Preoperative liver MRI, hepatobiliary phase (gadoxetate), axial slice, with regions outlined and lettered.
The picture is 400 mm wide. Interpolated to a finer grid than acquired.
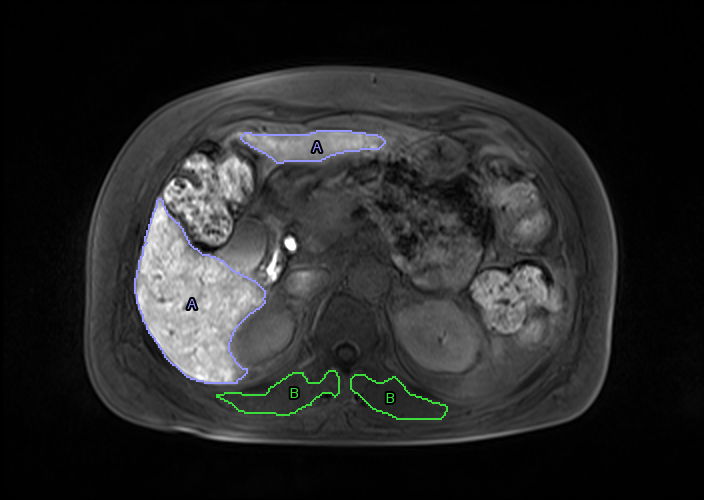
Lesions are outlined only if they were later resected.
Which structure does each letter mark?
A: liver
B: back muscle group (paraspinal)